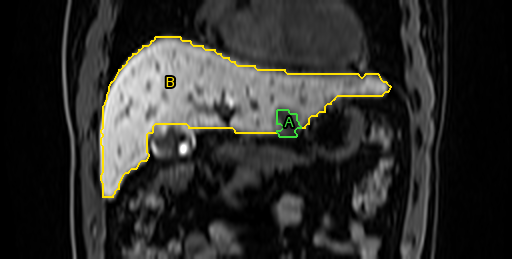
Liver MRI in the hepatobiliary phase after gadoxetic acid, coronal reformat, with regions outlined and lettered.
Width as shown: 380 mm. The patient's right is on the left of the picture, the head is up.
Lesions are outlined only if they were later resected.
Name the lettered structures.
A: liver lesion (later resected)
B: liver